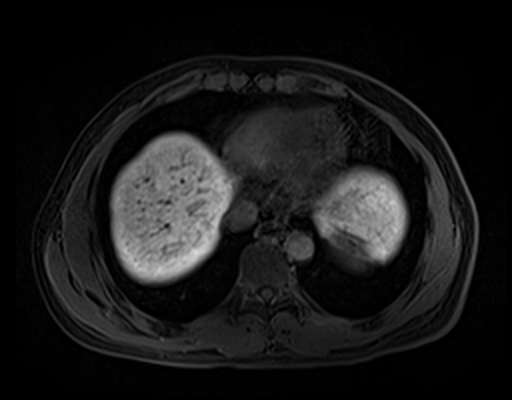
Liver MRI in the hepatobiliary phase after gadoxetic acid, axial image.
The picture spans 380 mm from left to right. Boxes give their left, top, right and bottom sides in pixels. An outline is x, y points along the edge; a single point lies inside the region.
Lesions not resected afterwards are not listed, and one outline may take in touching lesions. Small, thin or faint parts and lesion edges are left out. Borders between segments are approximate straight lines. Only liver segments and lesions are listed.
S2: left=318, top=172, right=405, bottom=259. S4 occupies outline (168, 134) (187, 134) (195, 138) (219, 162) (231, 180) (231, 195) (227, 205) (204, 197) (140, 155) (148, 144). S7 occupies outline (204, 224) (217, 224) (217, 239) (213, 247) (195, 265) (173, 277) (142, 279) (134, 275) (120, 257) (118, 246) (122, 244) (147, 242). S8 occupies outline (138, 156) (149, 160) (204, 198) (225, 206) (219, 221) (192, 225) (147, 241) (116, 245) (112, 233) (112, 192) (122, 170).
No resected lesion lies on this slice.